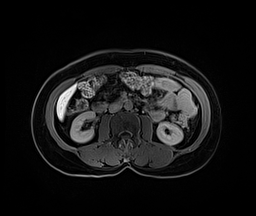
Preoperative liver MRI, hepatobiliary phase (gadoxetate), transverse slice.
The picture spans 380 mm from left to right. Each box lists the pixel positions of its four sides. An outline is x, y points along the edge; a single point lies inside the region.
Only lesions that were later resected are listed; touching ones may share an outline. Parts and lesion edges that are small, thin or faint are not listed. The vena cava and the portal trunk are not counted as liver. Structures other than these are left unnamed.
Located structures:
- Liver: outline (74, 85) (75, 85) (75, 89) (72, 93) (72, 94) (70, 96) (70, 97) (68, 99) (68, 100) (66, 102) (65, 106) (64, 107) (64, 111) (63, 112) (62, 118) (60, 119) (58, 117) (58, 115) (57, 114) (57, 103) (58, 102) (58, 100) (59, 99) (60, 96) (66, 90) (67, 90) (70, 87) (71, 87)
- Right back muscle group (paraspinal): left=82, top=145, right=124, bottom=166
- Left back muscle group (paraspinal): left=130, top=144, right=172, bottom=167